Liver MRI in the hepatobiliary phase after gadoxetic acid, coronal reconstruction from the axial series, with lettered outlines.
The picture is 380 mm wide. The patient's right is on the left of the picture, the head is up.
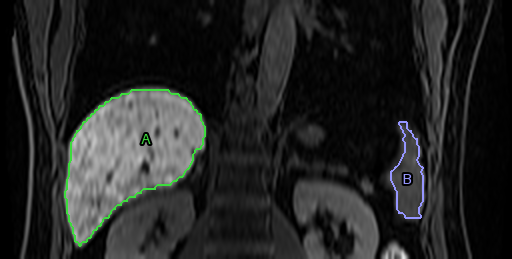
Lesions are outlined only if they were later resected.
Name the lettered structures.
A: liver
B: spleen